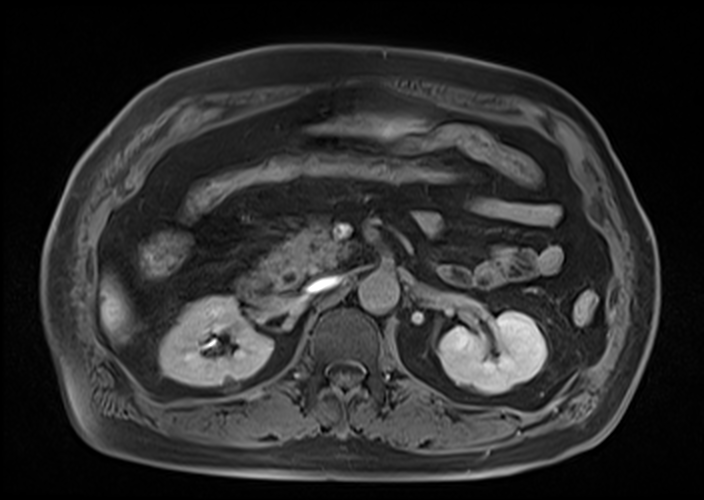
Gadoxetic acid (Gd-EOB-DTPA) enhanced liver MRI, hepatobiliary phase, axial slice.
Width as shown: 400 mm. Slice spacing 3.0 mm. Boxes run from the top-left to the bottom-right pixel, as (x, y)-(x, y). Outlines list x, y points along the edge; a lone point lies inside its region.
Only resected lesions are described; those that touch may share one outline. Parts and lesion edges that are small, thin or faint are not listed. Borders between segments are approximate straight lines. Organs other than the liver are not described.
{"segment VI": "(113, 313)"}